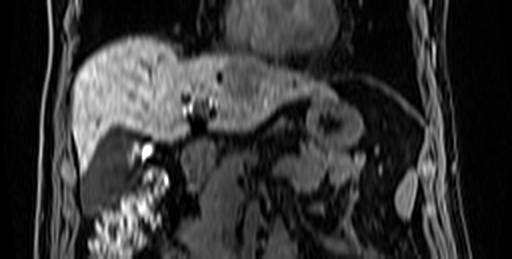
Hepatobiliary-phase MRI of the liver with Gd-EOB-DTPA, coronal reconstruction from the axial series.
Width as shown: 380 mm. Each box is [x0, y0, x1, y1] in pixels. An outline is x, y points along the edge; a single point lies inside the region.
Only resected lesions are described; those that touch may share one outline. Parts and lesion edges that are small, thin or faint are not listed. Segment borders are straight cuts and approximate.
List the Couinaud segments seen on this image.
Couinaud segments II, III, IV, V and VIII.
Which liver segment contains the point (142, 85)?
Couinaud segment IV.
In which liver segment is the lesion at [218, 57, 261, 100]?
Couinaud segment II.
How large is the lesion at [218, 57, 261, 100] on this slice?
About 37 mm.
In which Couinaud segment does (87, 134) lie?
Couinaud segment V.
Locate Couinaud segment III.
Outline 219,109 270,109 271,112 253,128 247,128 244,133 225,133 222,128 210,128 210,122 214,120.